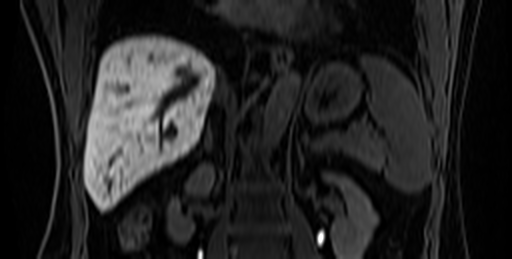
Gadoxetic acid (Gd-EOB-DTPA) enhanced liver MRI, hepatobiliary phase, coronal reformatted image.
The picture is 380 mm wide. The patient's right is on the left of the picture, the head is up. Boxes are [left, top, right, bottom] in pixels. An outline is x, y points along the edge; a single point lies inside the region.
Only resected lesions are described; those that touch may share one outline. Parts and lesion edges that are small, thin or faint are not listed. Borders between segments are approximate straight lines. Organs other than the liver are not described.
Couinaud segment V is seen at [84, 113, 191, 209]. Couinaud segment VI occupies outline 163,113 205,113 197,140 192,144 186,140 186,134 176,128 177,125 185,125 184,120 168,120 166,116 162,116. Couinaud segment VII is seen at outline 167,36 189,45 211,65 213,83 205,112 170,112 164,108 172,104 170,98 178,91 172,87 178,79 172,75 174,61 166,59 162,47. Couinaud segment VIII is seen at [92, 32, 177, 113].
This slice passes through no resected lesion.